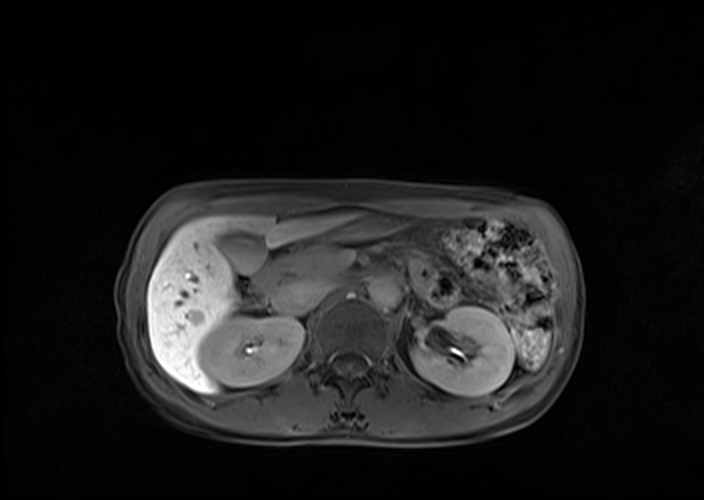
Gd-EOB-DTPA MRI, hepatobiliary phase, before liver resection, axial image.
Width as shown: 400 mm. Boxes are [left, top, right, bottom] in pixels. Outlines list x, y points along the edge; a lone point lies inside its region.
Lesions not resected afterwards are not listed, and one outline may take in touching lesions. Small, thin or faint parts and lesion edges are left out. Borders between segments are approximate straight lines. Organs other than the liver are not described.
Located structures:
- Segment III (left lateral section, inferior): outline 314,216 355,216 355,219 305,239 296,239 277,247 266,245 266,234 272,226 292,218
- Segment IV (left medial section): outline 224,214 265,214 275,218 275,225 265,235 252,233 249,229 222,229 220,218
- Segment V (right anterior section, inferior): outline 200,216 219,216 221,233 215,234 215,245 223,252 233,272 233,305 221,323 199,344 197,357 164,369 152,351 148,331 148,284 160,254 172,236 184,224
- Segment VI (right posterior section, inferior): outline 194,358 197,365 212,380 217,382 217,393 198,393 180,383 166,371 166,368 177,366
No resected lesion lies on this slice.